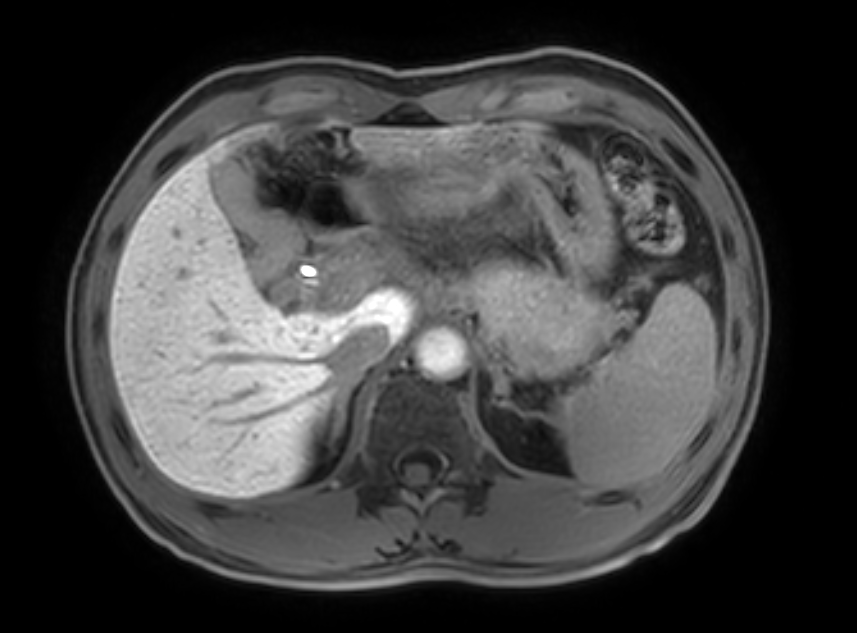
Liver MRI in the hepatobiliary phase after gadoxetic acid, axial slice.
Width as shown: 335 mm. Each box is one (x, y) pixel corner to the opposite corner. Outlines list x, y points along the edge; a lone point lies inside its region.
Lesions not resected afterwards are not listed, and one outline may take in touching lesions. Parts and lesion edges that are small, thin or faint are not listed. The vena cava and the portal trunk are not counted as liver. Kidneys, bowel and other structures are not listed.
The liver lies at outline 259,123 276,132 209,162 215,209 257,299 282,318 307,315 339,329 363,300 393,290 407,298 410,321 394,339 378,326 340,330 319,360 325,405 315,416 309,408 292,437 290,475 254,496 215,497 171,480 142,453 114,382 109,321 122,252 150,204 206,148 and point (454, 154). The spleen lies at (562, 286) to (712, 485).
This slice passes through no resected lesion.